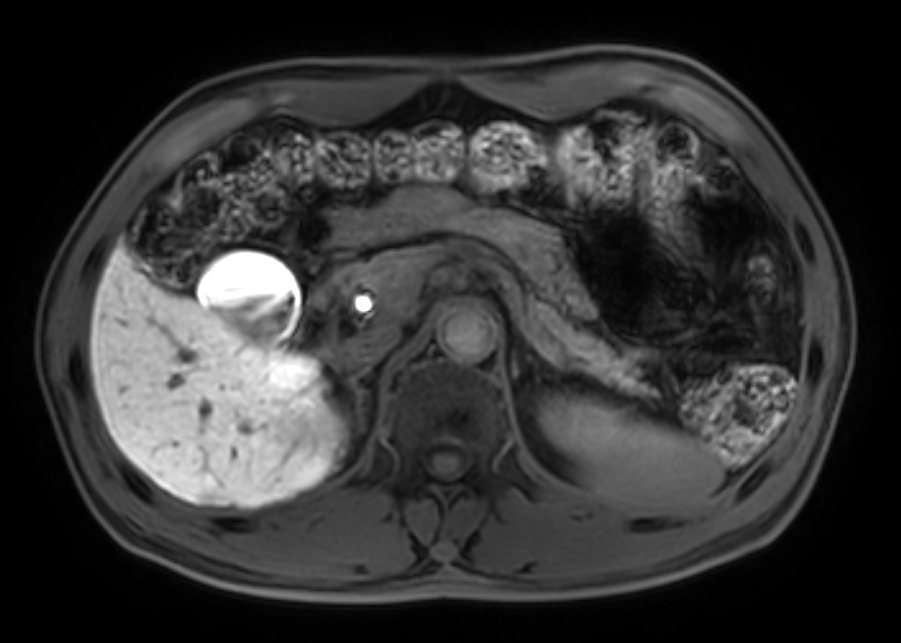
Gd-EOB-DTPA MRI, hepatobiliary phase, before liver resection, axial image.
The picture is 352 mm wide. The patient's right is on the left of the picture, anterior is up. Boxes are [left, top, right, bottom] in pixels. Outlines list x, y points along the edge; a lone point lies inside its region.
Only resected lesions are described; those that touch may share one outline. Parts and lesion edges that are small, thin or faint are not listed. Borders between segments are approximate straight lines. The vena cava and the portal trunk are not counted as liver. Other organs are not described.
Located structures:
- Liver: [91, 250, 334, 506]
- Spleen: [608, 437, 720, 502]
This slice passes through no resected lesion.